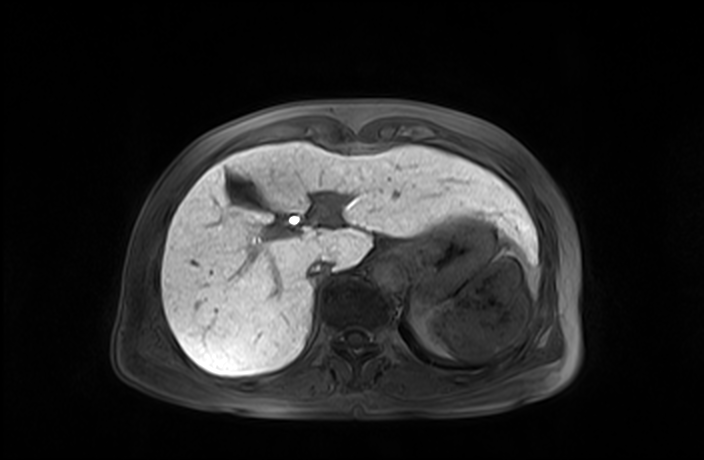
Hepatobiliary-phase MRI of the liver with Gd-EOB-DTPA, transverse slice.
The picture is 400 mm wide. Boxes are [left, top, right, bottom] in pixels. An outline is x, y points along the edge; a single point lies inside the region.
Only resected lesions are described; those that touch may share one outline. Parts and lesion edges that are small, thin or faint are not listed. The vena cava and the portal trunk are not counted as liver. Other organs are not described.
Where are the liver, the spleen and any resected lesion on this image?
The liver lies at outline 274,142 338,156 427,146 473,162 519,198 537,261 479,215 396,235 348,223 349,191 312,191 305,211 274,211 265,237 351,228 371,236 371,247 347,269 332,271 336,262 321,257 307,266 311,313 291,363 214,375 168,325 168,230 204,174. Spleen: outline 500,262 515,262 521,270 521,321 517,322 517,329 507,345 498,347 493,357 462,357 437,337 432,337 428,333 428,324 444,308 455,310 476,284 494,269 494,264.
This slice passes through no resected lesion.